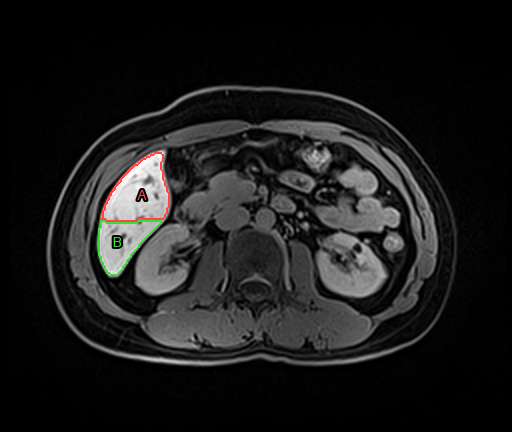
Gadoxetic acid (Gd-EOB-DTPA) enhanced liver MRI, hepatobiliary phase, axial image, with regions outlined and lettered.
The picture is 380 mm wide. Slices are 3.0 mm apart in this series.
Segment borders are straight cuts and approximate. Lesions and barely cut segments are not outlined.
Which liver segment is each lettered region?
A: S5
B: S6